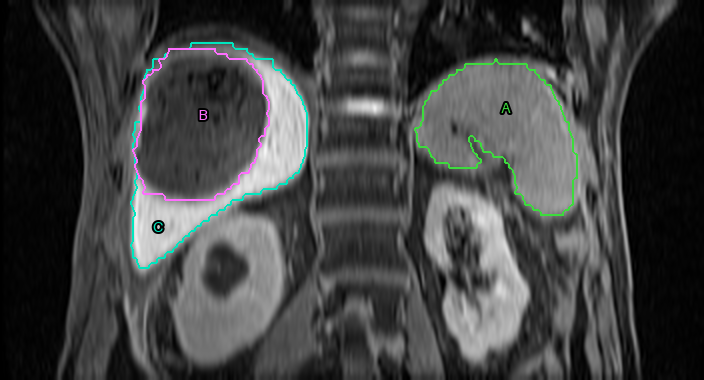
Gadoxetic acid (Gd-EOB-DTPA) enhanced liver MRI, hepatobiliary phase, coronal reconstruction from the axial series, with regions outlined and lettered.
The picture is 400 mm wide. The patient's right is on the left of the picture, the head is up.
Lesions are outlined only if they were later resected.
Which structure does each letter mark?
A: spleen
B: lesion (later resected)
C: liver